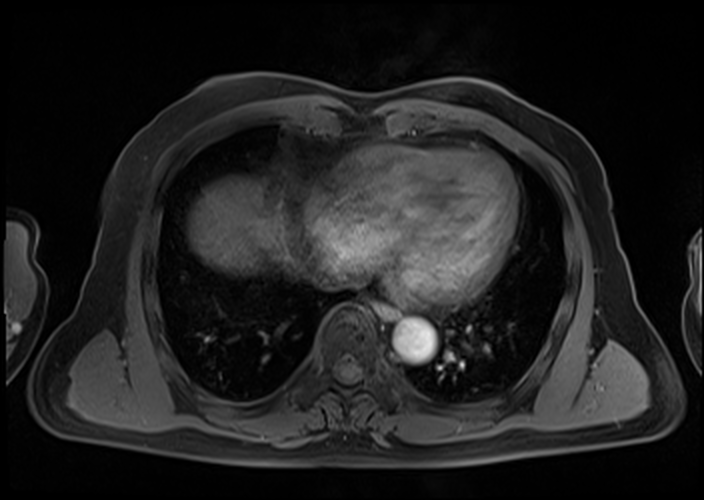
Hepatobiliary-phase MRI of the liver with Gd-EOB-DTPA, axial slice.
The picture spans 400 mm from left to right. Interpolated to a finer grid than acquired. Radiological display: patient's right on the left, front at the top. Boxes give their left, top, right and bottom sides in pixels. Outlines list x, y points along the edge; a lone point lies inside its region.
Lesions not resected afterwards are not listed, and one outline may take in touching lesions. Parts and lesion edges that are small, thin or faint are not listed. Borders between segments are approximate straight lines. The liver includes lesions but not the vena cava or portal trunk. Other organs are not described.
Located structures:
- Liver: outline (222, 186) (253, 188) (259, 196) (263, 215) (275, 228) (273, 245) (245, 267) (222, 269) (200, 261) (186, 237) (186, 222) (192, 208) (206, 192)